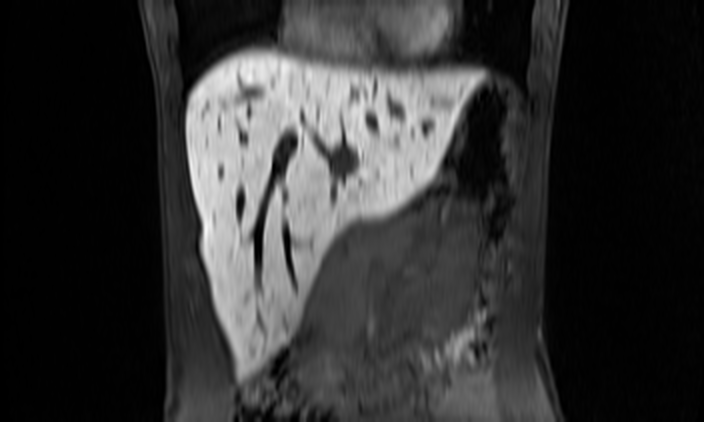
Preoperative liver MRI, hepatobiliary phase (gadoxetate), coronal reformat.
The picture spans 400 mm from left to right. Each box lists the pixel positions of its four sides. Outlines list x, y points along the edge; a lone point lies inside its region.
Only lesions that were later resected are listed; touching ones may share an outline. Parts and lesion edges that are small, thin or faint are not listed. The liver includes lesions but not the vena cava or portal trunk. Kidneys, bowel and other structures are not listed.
Liver: outline (243, 47) (316, 53) (321, 63) (395, 69) (397, 74) (446, 69) (449, 63) (480, 63) (489, 72) (457, 117) (435, 183) (378, 226) (353, 217) (315, 275) (303, 320) (289, 333) (291, 341) (248, 374) (246, 384) (237, 384) (238, 365) (216, 320) (216, 296) (202, 257) (204, 228) (188, 183) (184, 117) (196, 80).